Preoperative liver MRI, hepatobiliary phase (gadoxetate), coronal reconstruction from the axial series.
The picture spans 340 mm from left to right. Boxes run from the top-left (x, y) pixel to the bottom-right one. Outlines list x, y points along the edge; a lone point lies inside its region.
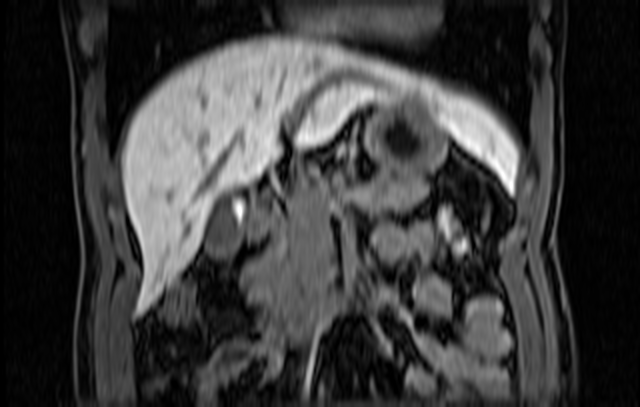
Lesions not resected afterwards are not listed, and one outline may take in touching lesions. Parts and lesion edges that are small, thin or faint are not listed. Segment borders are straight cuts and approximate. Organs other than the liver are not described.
{"segment II (left lateral section, superior)": "(304, 45) to (493, 118)", "segment III (left lateral section, inferior)": "box (298, 118) to (343, 146) and outline 493,118 497,120 499,128 505,131 515,154 512,191 504,185 502,176 492,168 486,157 479,157 468,146 463,146 458,137 440,122 440,119", "segment IV (left medial section)": "outline 252,40 306,40 309,77 303,106 297,106 294,112 285,112 279,120 277,156 254,180 247,180 244,148 254,105", "segment V (right anterior section, inferior)": "outline 125,164 243,164 245,171 242,186 230,186 213,199 199,247 144,310 138,309 144,261 140,238 126,202", "segment VIII (right anterior section, superior)": "(126, 40) to (253, 163)"}
No lesion that was later resected is cut by this slice.